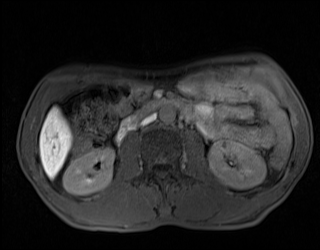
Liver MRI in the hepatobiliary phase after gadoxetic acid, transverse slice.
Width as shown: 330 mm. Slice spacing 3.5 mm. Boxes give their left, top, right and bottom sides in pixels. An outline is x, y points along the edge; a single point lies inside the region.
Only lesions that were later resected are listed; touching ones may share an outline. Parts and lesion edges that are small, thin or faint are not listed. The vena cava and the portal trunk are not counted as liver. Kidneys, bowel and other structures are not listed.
The liver occupies outline (54, 105) (60, 109) (67, 121) (72, 136) (72, 146) (64, 165) (51, 180) (42, 165) (39, 154) (39, 137) (44, 119). The right paraspinal muscle group occupies outline (125, 185) (136, 189) (150, 187) (157, 192) (158, 201) (153, 208) (155, 212) (153, 218) (139, 222) (104, 222) (82, 216) (69, 208) (69, 204) (72, 202) (91, 203). The left paraspinal muscle group is seen at (196, 201).
No resected lesion lies on this slice.